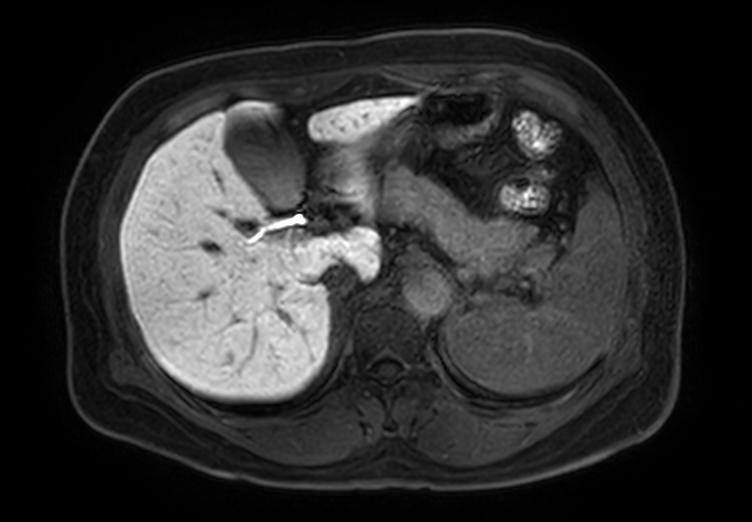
Preoperative liver MRI, hepatobiliary phase (gadoxetate), transverse slice.
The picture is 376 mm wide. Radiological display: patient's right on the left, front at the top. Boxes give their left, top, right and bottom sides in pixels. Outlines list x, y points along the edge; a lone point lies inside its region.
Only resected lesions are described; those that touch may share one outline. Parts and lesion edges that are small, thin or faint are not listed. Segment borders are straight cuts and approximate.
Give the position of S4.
Outline (240, 100) (250, 102) (255, 100) (260, 104) (271, 102) (275, 104) (277, 111) (275, 115) (232, 115) (227, 118) (220, 137) (206, 118) (212, 114) (227, 112) (228, 108) (235, 106).
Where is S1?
Outline (360, 226) (371, 228) (377, 234) (379, 242) (379, 267) (375, 275) (369, 279) (364, 279) (349, 263) (341, 259) (333, 263) (326, 263) (314, 243) (318, 238) (347, 234) (350, 230).
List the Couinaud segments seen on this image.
S1, S3, S4, S5 and S6.
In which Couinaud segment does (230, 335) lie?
S6.